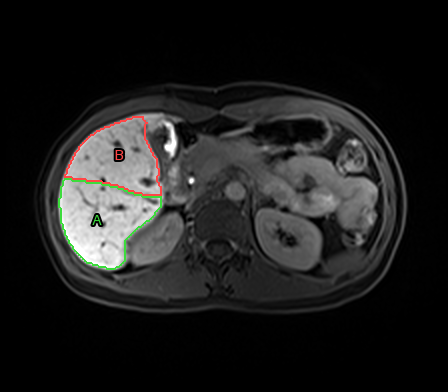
Gadoxetic acid (Gd-EOB-DTPA) enhanced liver MRI, hepatobiliary phase, transverse slice, with regions outlined and lettered.
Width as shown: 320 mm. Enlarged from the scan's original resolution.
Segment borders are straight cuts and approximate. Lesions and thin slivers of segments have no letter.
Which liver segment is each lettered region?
A: segment 6
B: segment 5